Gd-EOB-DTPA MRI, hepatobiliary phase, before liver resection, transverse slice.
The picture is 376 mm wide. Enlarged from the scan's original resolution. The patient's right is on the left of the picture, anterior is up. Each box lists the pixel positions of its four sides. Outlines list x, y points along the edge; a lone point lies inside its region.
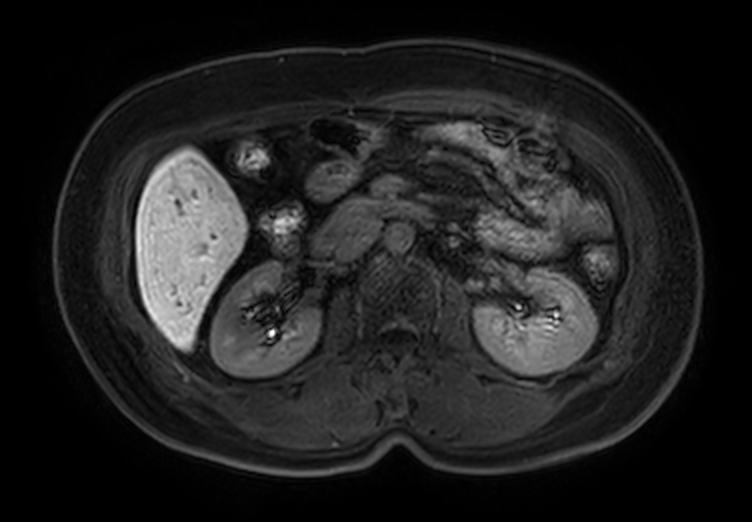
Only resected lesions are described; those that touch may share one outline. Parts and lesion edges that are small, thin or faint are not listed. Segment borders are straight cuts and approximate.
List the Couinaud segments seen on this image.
S5 and S6.
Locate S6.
left=140, top=284, right=215, bottom=347.
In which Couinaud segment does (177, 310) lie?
S6.
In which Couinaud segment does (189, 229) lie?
S5.